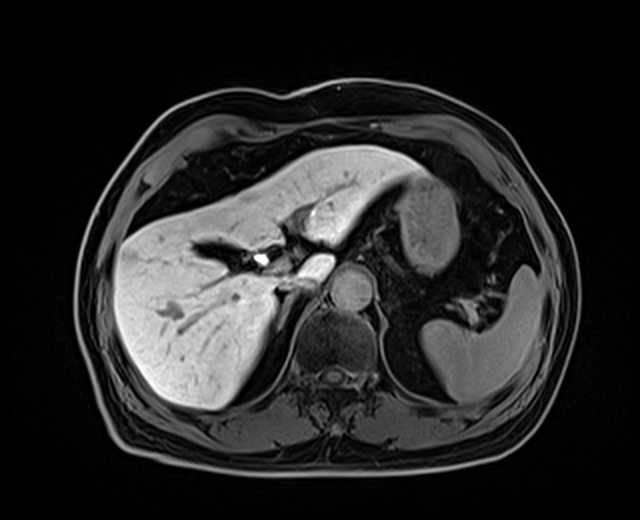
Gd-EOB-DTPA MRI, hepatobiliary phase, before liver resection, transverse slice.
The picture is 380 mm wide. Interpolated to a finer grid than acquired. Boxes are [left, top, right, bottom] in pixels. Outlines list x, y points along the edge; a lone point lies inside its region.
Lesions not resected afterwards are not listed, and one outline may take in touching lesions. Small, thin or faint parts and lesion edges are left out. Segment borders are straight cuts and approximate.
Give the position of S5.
Outline 194,210 203,214 217,234 217,237 193,242 191,249 198,258 223,264 228,276 253,274 273,278 275,283 116,313 114,272 122,244 140,228 156,220.
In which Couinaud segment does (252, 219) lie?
S4.
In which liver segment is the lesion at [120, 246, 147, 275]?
S5.
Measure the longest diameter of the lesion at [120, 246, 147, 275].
About 21 mm.
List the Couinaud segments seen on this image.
S1, S3, S4, S5 and S6.